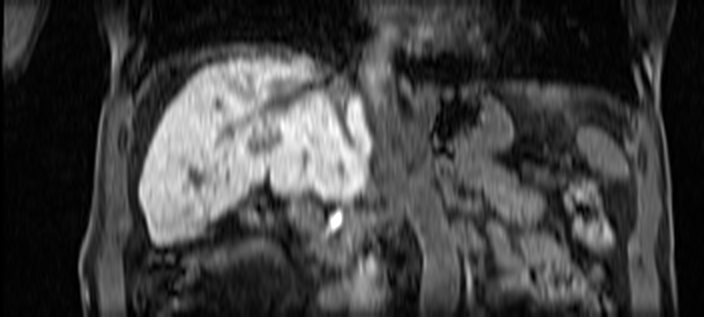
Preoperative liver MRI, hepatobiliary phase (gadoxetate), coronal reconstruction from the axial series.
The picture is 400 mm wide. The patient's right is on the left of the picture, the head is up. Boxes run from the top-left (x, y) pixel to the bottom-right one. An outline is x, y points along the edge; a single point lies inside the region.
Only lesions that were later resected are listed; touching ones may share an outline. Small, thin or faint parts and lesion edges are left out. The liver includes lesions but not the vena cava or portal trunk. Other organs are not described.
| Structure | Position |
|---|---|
| liver | (140, 48) to (371, 242) |
| spleen | outline 583,127 596,127 599,132 604,132 613,146 619,149 623,159 621,167 629,172 619,173 616,179 611,179 608,173 593,163 580,146 |
This slice passes through no resected lesion.